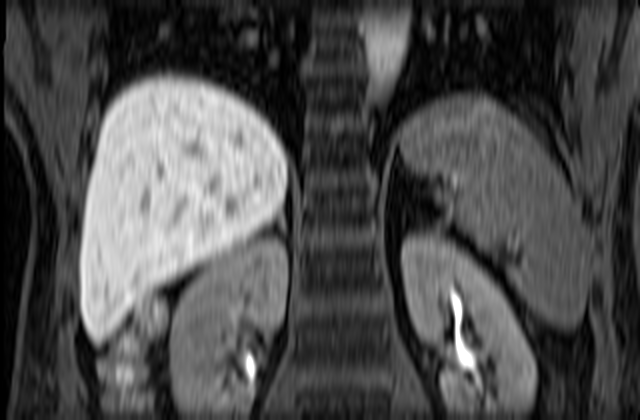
Liver MRI in the hepatobiliary phase after gadoxetic acid, coronal reformatted image.
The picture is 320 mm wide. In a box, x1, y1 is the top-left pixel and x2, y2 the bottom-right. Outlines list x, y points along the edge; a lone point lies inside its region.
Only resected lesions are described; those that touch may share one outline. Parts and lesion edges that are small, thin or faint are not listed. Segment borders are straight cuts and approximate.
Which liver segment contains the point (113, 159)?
Segment VIII.
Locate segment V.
Outline 86,210 119,210 119,222 113,250 99,271 91,274 89,285 82,287 80,253.
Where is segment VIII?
Outline 117,98 123,99 123,110 127,113 125,131 129,134 133,159 119,197 119,209 86,209 100,134 106,113.
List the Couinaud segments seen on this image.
Segments V, VI, VII and VIII.
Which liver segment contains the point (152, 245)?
Segment VI.